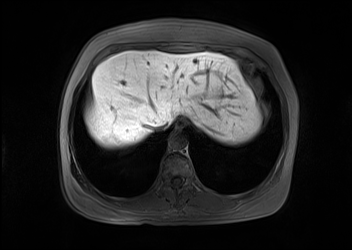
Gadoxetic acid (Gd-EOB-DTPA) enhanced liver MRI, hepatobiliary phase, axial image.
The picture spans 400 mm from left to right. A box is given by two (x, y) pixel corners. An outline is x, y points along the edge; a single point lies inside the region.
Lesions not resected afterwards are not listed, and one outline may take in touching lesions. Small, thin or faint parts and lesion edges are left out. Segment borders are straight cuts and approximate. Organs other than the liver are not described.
Segment II (left lateral section, superior) is seen at outline (204, 52) (217, 53) (232, 60) (241, 74) (244, 83) (249, 87) (252, 93) (261, 120) (256, 132) (245, 140) (230, 142) (219, 139) (186, 115) (175, 114) (174, 116) (176, 56). Segment IV (left medial section) is seen at outline (137, 51) (157, 52) (175, 56) (173, 116) (171, 116) (165, 123) (163, 123) (125, 53). Segment VII (right posterior section, superior) lies at outline (86, 109) (148, 127) (150, 128) (150, 131) (143, 138) (128, 144) (104, 144) (98, 141) (88, 128) (84, 115). Segment VIII (right anterior section, superior): outline (117, 53) (125, 54) (163, 124) (149, 127) (86, 108) (90, 94) (90, 79) (94, 70) (102, 62).
This slice passes through no resected lesion.